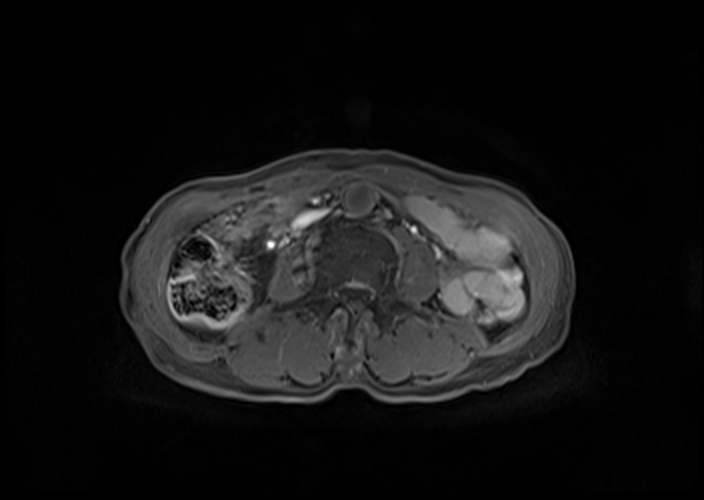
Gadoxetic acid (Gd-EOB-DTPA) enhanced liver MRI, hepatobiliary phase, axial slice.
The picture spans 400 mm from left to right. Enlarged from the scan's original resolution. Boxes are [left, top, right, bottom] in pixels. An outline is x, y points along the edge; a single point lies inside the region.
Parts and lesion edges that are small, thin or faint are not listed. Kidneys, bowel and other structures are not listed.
{"right paraspinal musculature": "[228, 312, 341, 387]", "left paraspinal musculature": "[368, 318, 469, 383]"}